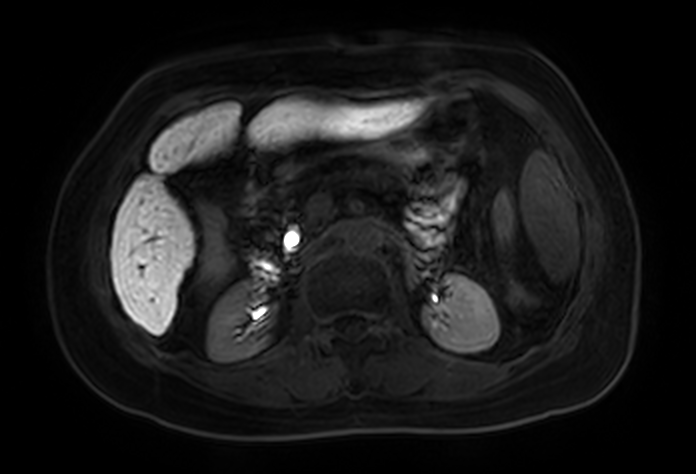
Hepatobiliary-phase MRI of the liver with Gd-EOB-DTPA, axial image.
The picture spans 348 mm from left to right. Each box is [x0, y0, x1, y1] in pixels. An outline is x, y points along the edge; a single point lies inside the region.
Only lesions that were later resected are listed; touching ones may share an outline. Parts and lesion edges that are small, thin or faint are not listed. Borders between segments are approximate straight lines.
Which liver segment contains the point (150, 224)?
Segment V (right anterior section, inferior).
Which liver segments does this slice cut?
Segments III, IV, V and VI.
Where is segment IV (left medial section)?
Outline 216,102 235,102 241,108 237,135 173,173 158,173 150,161 152,142 172,124 199,114.